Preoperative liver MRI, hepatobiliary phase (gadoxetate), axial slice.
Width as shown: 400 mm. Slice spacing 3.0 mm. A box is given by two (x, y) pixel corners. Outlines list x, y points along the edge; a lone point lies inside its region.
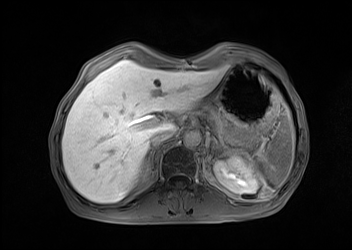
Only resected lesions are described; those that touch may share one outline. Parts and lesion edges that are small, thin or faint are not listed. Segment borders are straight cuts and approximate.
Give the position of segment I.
Outline (161, 123) (170, 123) (171, 124) (172, 124) (176, 128) (176, 131) (172, 131) (171, 130) (169, 130) (168, 131) (164, 131) (163, 132) (155, 132) (154, 133) (153, 133) (152, 127) (155, 126) (157, 124) (160, 124).
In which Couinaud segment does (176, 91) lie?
Segment III.
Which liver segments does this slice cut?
Segments I, III, IV, VII and VIII.
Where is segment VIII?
Outline (90, 81) (95, 82) (148, 133) (147, 142) (91, 155) (90, 157) (79, 157) (63, 161) (62, 137) (66, 119) (74, 100).
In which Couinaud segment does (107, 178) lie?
Segment VII.